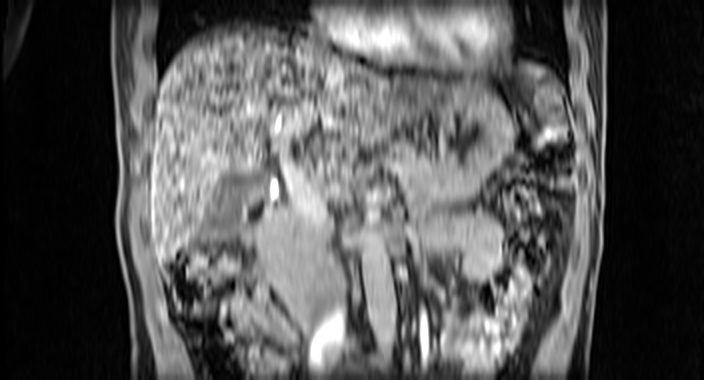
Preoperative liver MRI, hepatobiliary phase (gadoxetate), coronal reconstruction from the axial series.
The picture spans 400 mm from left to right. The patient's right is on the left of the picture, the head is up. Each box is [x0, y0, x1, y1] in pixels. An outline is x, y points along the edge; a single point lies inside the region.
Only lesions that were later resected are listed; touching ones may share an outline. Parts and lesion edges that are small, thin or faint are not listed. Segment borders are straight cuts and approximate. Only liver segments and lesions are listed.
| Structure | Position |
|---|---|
| Couinaud segment I | outline 325,142 354,142 355,146 359,148 359,151 329,152 327,156 333,159 335,167 339,170 339,172 317,173 316,164 310,154 322,153 324,151 |
| Couinaud segment II | [322, 53, 431, 126] |
| Couinaud segment III | outline 321,126 387,127 387,130 379,133 381,146 375,151 372,147 359,147 354,141 325,141 322,152 312,152 312,128 |
| Couinaud segment IV | outline 239,26 272,26 285,42 314,42 327,64 321,125 311,128 306,147 271,152 266,168 238,168 238,154 230,151 230,117 242,114 240,91 256,88 242,77 |
| Couinaud segment V | [148, 132, 237, 268] |
| Couinaud segment VIII | outline 211,26 237,27 237,51 243,54 241,77 244,84 254,84 255,88 239,91 237,109 241,114 229,117 231,131 156,131 154,117 166,69 184,48 196,42 |
No lesion that was later resected is cut by this slice.